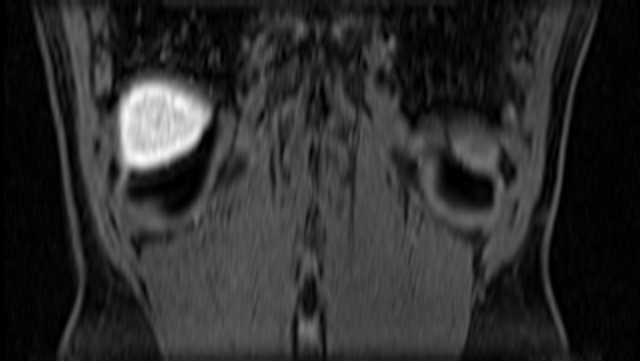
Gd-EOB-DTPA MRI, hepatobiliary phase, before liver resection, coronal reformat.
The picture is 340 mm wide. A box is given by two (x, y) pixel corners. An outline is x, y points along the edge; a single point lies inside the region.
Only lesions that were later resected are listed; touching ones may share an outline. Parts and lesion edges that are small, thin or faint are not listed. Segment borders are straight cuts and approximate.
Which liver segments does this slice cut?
S6 and S7.
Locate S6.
(120, 112)-(205, 168).
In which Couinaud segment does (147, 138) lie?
S6.